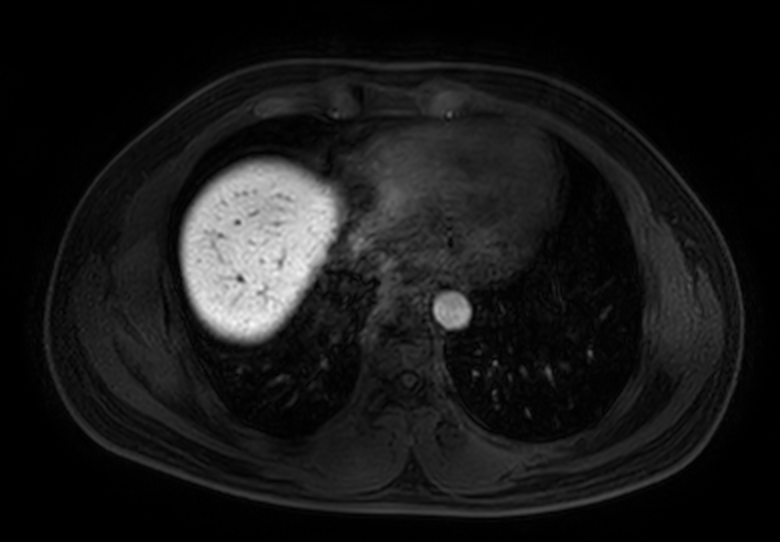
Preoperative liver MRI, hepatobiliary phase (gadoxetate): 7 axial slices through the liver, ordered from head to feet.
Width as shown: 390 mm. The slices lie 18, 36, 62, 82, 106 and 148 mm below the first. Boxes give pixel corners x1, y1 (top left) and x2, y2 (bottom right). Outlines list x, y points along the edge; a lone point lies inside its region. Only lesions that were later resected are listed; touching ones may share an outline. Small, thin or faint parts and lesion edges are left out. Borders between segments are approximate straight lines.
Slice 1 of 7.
Cuts Couinaud segments IV, VII and VIII.
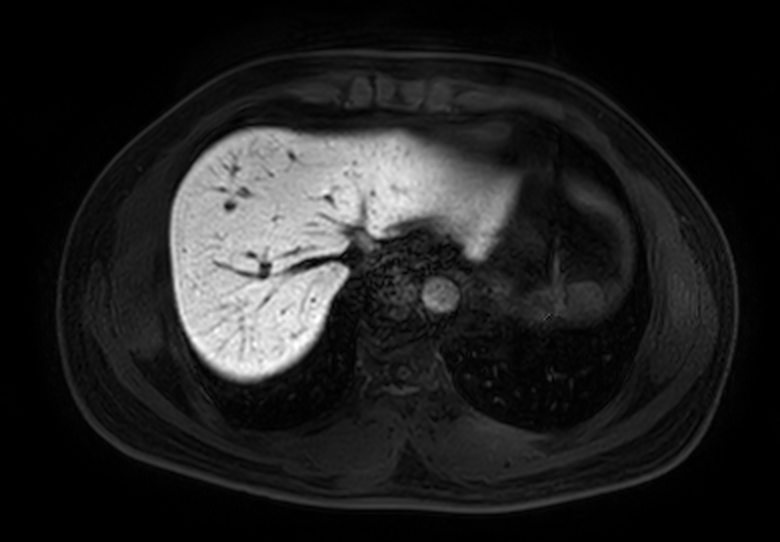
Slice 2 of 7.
Cuts Couinaud segments II, IV, VII and VIII.
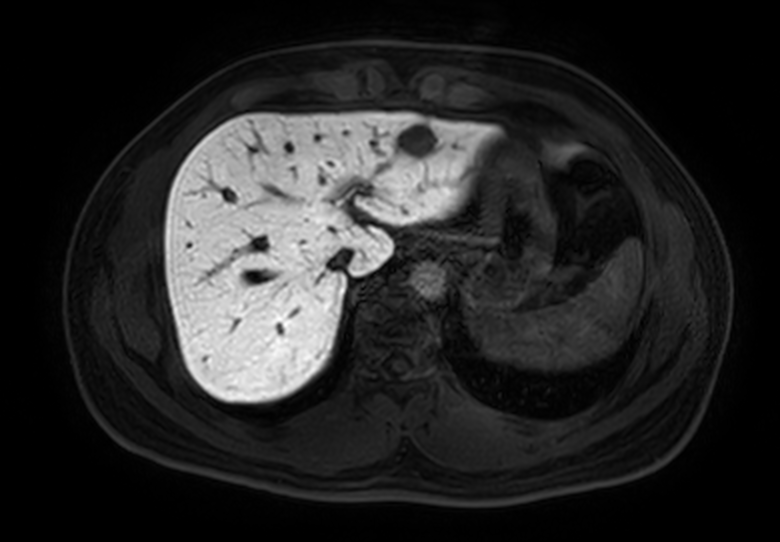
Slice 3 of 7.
Cuts Couinaud segments I, II, IV, VII and VIII. Lesion at x1=398 y1=122 x2=435 y2=157, lying in Couinaud segment II, measuring 20 mm on this slice, hypointense to the surrounding liver.
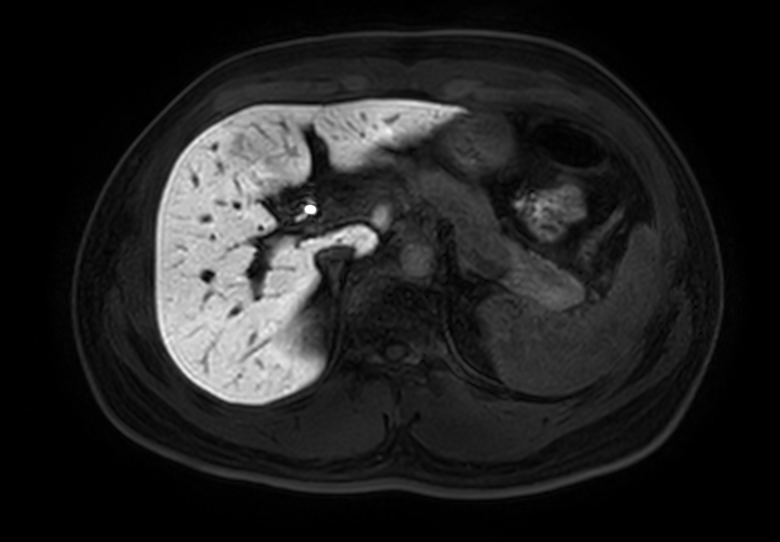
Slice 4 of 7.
Cuts Couinaud segments I, III, IV, V and VI.
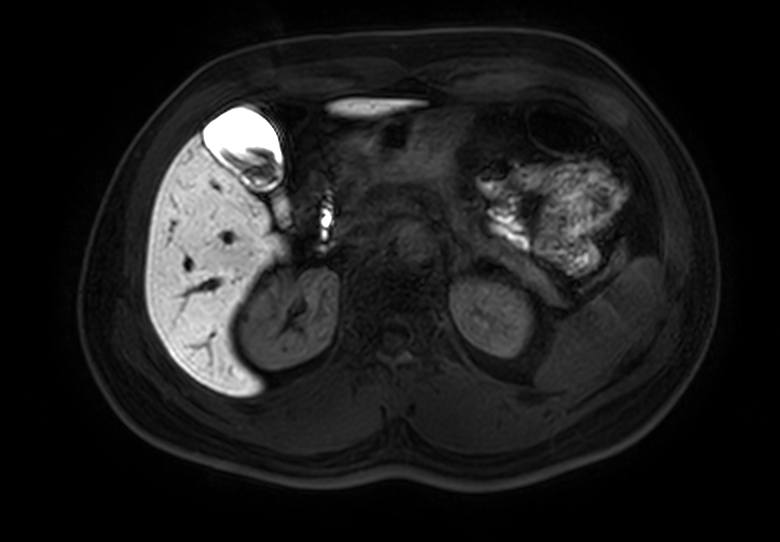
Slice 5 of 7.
Cuts Couinaud segments III, V and VI.
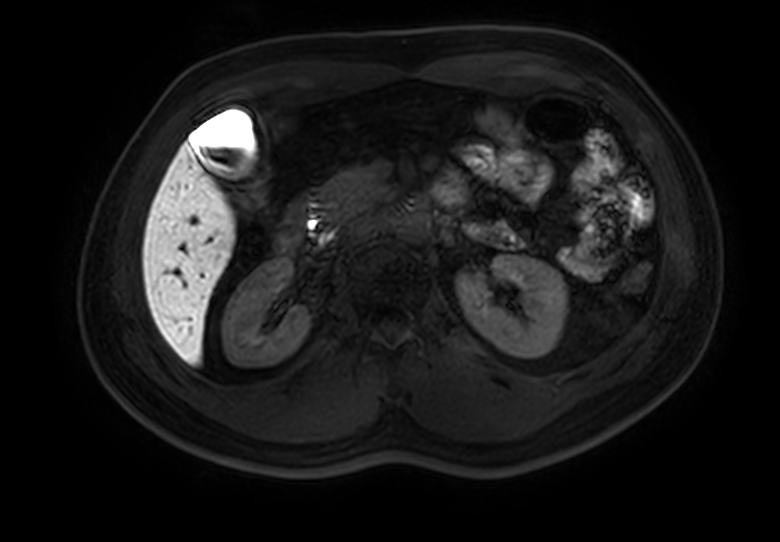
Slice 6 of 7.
Cuts Couinaud segments V and VI.
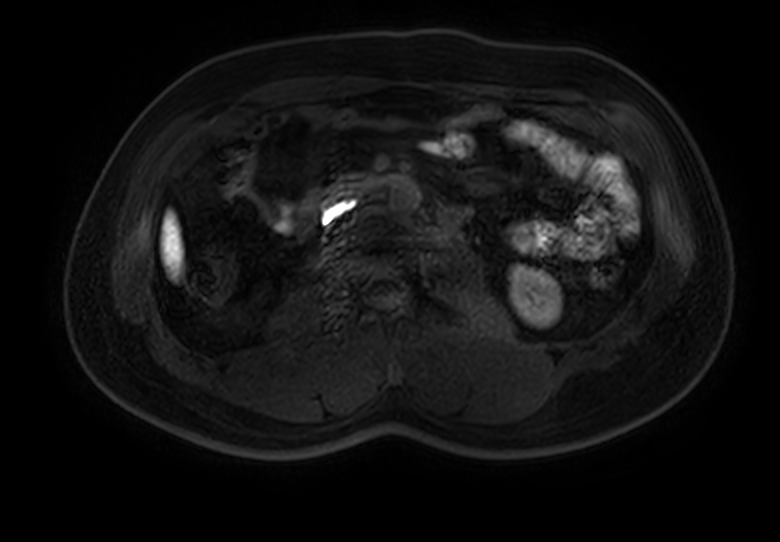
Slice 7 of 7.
Cuts the liver.
Impression: lesion in Couinaud segment II, up to 20 mm across; later resected. Pathology result on record: primary intrahepatic bile duct lymphoepithelioma-like carcinoma. Non-tumoral liver on pathology: fibrosis or cirrhosis.